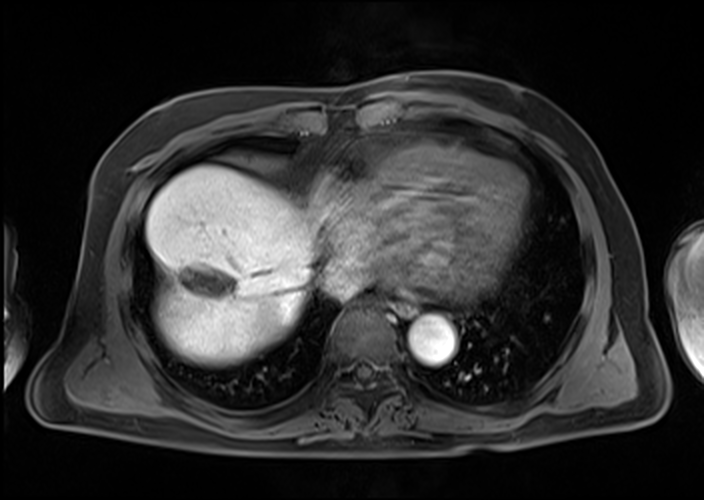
Gadoxetic acid (Gd-EOB-DTPA) enhanced liver MRI, hepatobiliary phase, axial slice.
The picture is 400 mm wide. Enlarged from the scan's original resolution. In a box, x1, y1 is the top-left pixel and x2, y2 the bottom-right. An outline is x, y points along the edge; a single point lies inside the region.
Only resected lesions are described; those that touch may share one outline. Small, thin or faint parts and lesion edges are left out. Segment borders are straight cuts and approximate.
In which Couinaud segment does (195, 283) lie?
Segment VIII (right anterior section, superior).
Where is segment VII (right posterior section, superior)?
Outline 296,290 303,290 303,301 287,329 269,343 233,359 194,357 178,351 158,321 160,316.
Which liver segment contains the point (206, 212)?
Segment IV (left medial section).
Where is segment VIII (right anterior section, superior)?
Outline 158,256 305,264 311,275 293,291 158,315 154,300 170,283.
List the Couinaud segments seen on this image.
Segments IV, VII and VIII.